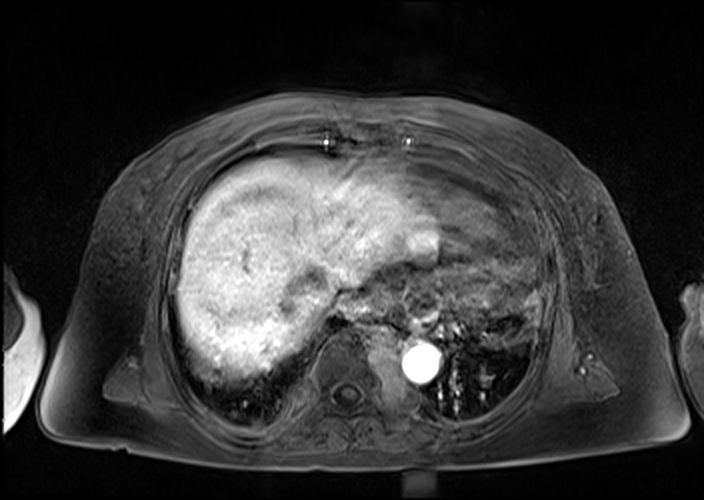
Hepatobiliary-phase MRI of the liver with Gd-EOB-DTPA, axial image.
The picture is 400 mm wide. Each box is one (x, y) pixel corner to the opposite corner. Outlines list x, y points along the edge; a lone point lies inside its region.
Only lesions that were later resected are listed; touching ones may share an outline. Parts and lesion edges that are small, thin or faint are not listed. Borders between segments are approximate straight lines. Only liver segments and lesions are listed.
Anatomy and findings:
- Couinaud segment II: outline 356,186 383,186 393,190 423,225 414,227 407,234 395,259 374,267 357,285 348,285 343,279 326,279 326,276
- Couinaud segment IV: outline 262,162 289,164 332,184 347,184 353,188 351,203 325,276 331,281 318,275 218,185 232,172
- Couinaud segment VII: outline 180,304 315,304 315,309 299,335 269,363 255,369 220,369 210,365 196,351
- Couinaud segment VIII: outline 216,186 315,272 309,277 298,277 289,286 292,296 304,286 323,288 328,282 333,284 333,295 323,303 178,301 182,254 190,226 204,198
No lesion that was later resected is cut by this slice.